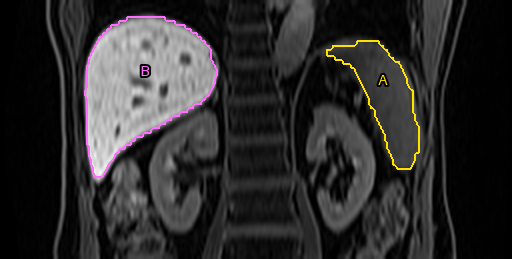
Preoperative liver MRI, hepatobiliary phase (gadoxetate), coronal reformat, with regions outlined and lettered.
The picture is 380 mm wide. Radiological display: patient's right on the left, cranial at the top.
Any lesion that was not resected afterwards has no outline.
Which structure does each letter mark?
A: spleen
B: liver